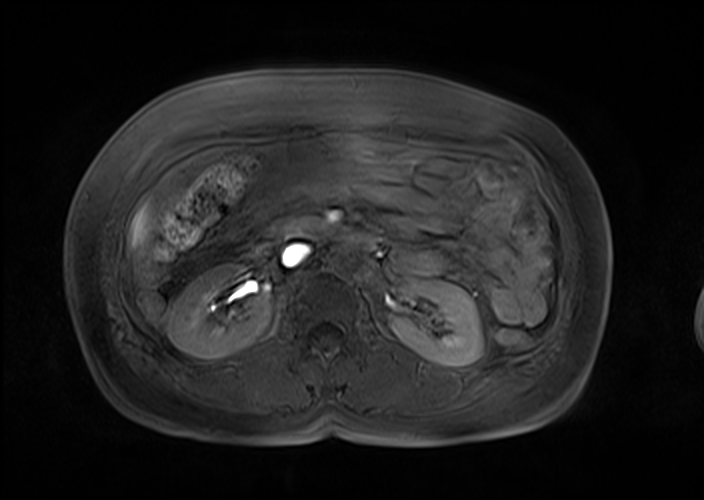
Liver MRI in the hepatobiliary phase after gadoxetic acid, transverse slice.
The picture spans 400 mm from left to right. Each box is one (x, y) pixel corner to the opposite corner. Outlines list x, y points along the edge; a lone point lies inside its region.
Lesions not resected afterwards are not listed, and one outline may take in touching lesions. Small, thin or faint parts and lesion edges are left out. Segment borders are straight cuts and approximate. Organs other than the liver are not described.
Located structures:
- Segment VI: (140, 227)
No resected lesion lies on this slice.